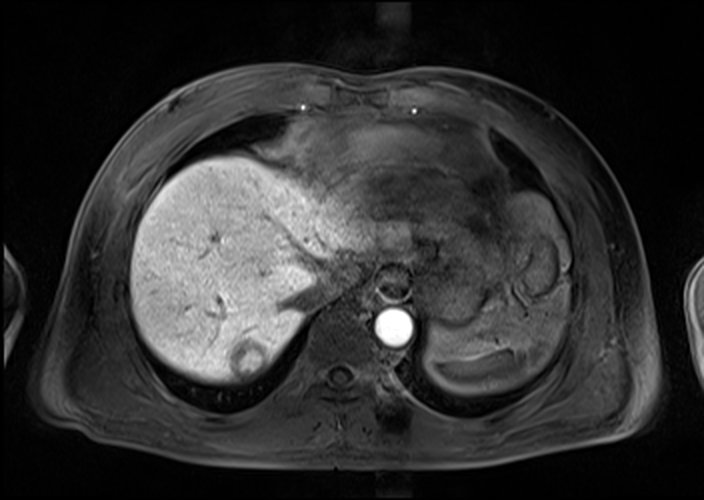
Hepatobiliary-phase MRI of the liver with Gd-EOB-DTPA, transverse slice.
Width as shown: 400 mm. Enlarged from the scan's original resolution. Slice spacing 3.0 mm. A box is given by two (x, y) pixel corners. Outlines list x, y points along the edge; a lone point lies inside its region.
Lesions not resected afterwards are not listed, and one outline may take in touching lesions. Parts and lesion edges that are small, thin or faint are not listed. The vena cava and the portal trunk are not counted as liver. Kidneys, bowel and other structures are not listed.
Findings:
- Liver: (132, 156)-(371, 383)
- Focal liver lesion: (228, 338)-(267, 379); 24 mm across on this slice; darker than the surrounding parenchyma